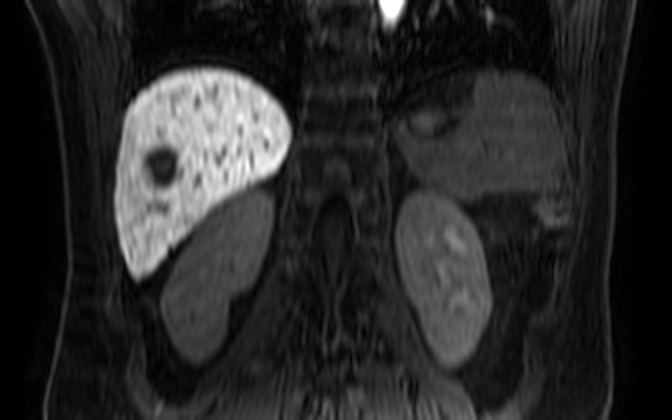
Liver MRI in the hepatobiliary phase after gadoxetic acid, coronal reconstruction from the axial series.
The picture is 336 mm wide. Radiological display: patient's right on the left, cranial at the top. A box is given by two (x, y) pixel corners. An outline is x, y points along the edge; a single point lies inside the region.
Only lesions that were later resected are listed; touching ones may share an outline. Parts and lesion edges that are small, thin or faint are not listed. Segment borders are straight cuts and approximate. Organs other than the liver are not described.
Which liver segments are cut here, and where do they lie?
Segment VI is seen at outline (121, 148) (285, 150) (270, 175) (215, 203) (167, 249) (152, 271) (137, 279) (120, 242) (118, 201) (114, 194). Segment VII is seen at outline (189, 68) (224, 68) (262, 88) (279, 105) (289, 125) (287, 146) (122, 147) (126, 117) (138, 97) (171, 72) (186, 72). Lesion: outline (155, 148) (172, 148) (177, 153) (175, 162) (181, 169) (179, 173) (181, 178) (176, 183) (154, 182) (152, 173) (148, 170) (150, 165) (144, 157) (147, 152) (152, 152), located in segment VI, measuring 22 mm on this slice, hypointense relative to the liver.